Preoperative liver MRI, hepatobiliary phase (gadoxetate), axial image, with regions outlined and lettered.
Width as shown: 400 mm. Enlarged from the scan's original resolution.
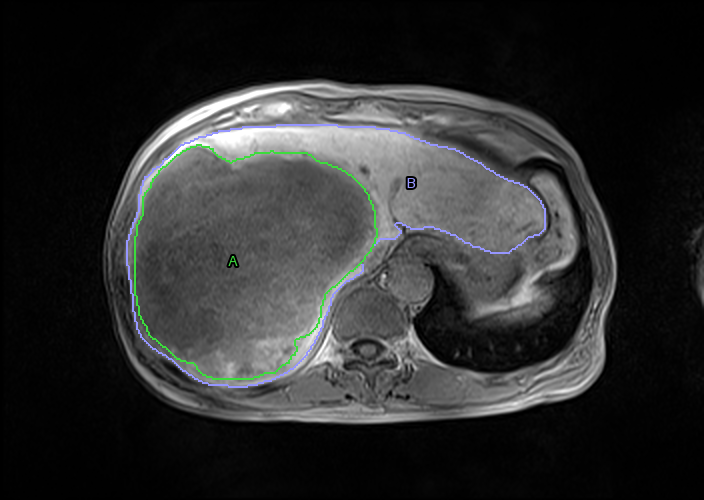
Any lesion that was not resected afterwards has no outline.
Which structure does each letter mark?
A: focal liver lesion (later resected)
B: liver